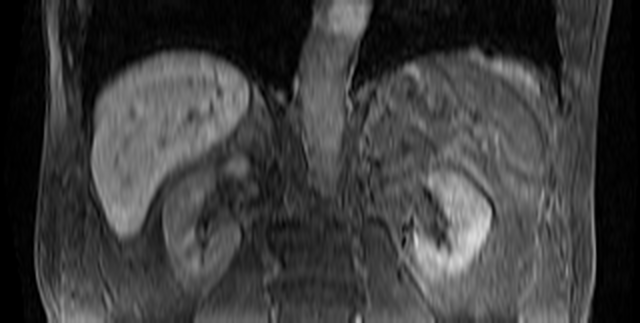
Hepatobiliary-phase MRI of the liver with Gd-EOB-DTPA, coronal reconstruction from the axial series.
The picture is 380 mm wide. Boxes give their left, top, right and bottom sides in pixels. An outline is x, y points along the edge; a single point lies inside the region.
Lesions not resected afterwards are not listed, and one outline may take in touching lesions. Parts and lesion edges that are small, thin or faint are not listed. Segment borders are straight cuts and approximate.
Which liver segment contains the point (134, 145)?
S6.
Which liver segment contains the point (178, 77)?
S7.
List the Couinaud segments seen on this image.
S6 and S7.